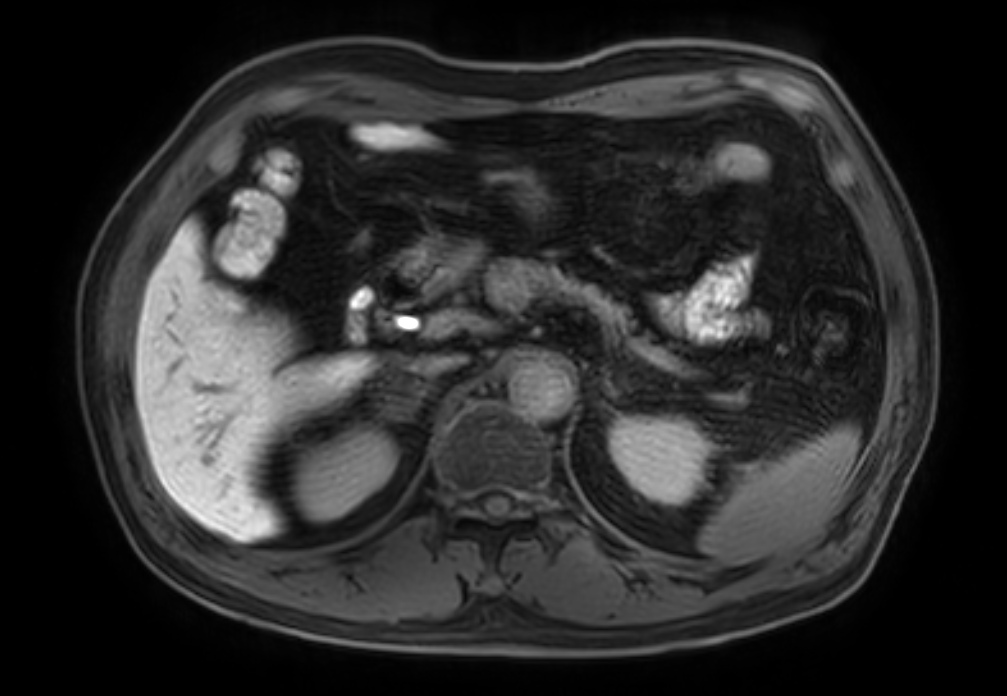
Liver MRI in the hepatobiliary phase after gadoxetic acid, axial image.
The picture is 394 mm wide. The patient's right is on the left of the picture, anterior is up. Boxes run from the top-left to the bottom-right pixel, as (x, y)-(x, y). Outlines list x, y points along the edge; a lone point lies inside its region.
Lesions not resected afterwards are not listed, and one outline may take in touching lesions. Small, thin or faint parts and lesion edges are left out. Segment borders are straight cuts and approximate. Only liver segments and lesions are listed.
Segment III occupies (347, 122)-(445, 151). Segment V: outline (174, 237) (201, 249) (206, 277) (227, 314) (276, 328) (282, 366) (308, 366) (360, 349) (372, 354) (375, 363) (362, 380) (359, 374) (339, 392) (272, 425) (257, 444) (156, 478) (144, 437) (132, 350) (148, 281). Segment VI: outline (255, 445) (244, 463) (242, 479) (247, 496) (267, 516) (269, 532) (250, 541) (230, 541) (195, 525) (169, 502) (154, 479).
This slice passes through no resected lesion.